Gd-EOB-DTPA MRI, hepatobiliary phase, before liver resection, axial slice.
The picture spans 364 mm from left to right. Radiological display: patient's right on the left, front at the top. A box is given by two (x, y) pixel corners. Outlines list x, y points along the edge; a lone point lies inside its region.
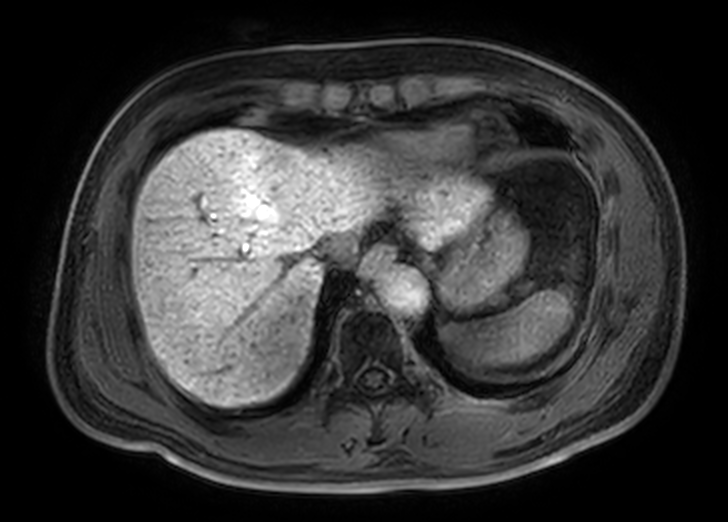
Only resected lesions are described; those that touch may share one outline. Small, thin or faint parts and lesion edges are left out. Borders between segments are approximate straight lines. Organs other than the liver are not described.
Segment II: (348, 190). Segment IV: (269, 174). Segment VII lies at (233, 333). Segment VIII is seen at (183, 218).
No resected lesion lies on this slice.